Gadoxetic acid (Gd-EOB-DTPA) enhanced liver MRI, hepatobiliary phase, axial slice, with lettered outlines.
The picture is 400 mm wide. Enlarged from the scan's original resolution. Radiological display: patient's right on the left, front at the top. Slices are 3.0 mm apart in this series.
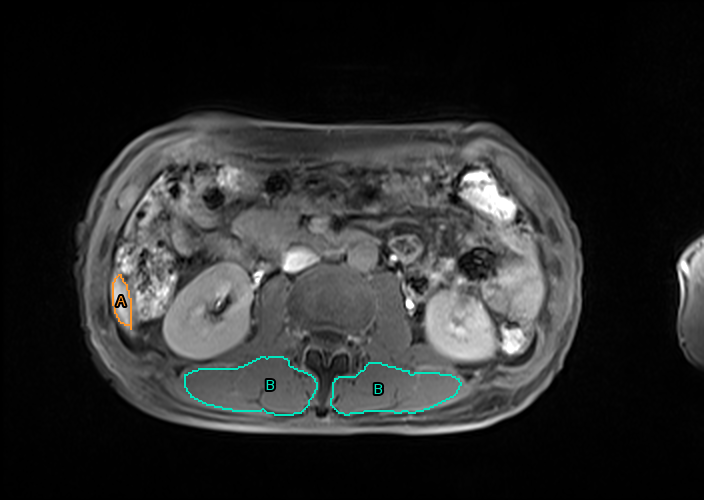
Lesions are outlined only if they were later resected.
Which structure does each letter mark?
A: liver
B: paraspinal muscle group (erector spinae)